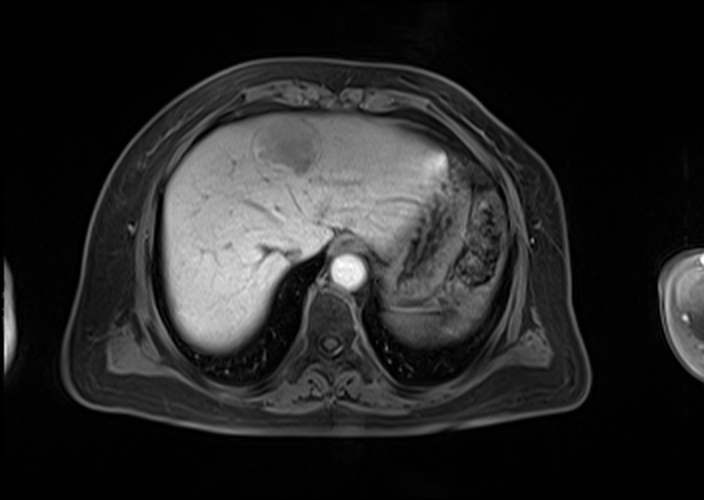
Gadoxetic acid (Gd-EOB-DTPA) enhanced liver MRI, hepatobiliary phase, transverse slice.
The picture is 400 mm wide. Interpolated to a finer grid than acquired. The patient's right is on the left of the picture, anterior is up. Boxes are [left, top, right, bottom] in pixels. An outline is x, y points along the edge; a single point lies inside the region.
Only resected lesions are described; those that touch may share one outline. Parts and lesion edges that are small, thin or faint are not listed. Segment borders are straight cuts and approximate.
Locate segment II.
Outline 302,118 333,118 375,128 401,140 416,154 435,164 437,179 433,191 411,212 391,245 372,245 341,225 321,229 308,227 300,171.
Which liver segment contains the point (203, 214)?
Segment VIII.
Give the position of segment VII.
Outline 250,248 279,252 289,260 289,267 283,270 265,302 259,323 229,351 200,351 188,345 178,331 170,309 166,254.
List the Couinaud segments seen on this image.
Segments I, II, IV, VII and VIII.
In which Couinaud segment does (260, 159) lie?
Segment IV.
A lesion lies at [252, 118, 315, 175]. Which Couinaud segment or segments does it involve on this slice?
Segment IV, partly also segment II.
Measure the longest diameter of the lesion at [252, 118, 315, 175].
About 37 mm.
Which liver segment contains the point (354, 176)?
Segment II.
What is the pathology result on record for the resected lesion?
Hepatocellular carcinoma.